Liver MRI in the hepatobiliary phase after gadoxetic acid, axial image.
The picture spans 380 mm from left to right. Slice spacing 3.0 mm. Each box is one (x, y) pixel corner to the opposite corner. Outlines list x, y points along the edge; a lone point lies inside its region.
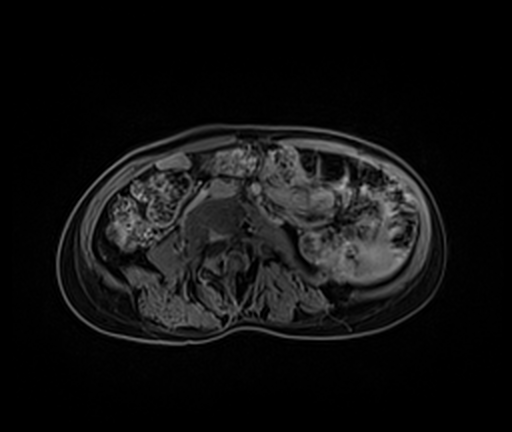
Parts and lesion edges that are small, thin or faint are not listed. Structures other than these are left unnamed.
{"right paraspinal musculature": "(138, 282) to (225, 327)", "left paraspinal musculature": "(252, 264) to (331, 323)"}